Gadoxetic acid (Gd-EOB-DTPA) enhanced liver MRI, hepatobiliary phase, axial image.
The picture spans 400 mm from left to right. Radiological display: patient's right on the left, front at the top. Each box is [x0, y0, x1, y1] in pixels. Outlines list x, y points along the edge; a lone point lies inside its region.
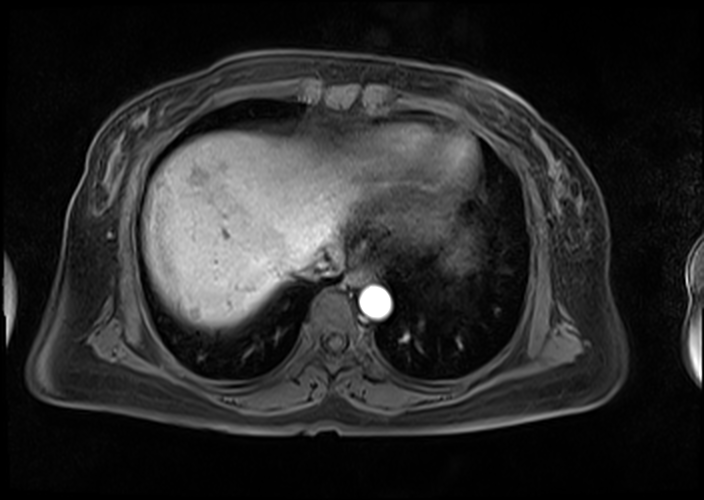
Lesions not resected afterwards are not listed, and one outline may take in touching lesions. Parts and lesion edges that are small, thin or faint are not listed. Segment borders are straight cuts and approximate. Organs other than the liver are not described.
Anatomy and findings:
- Segment II: [326, 168, 345, 235]
- Segment IV: outline 228,132 297,146 327,164 325,239 309,255 296,243 216,137
- Segment VII: outline 274,278 285,279 243,317 225,325 198,323 164,295
- Segment VIII: outline 212,136 219,140 309,257 287,277 162,293 146,261 150,192 160,168 178,150
- Liver lesion: [190, 308, 199, 321]; in segment VII; measuring 8 mm on this slice; hypointense to the surrounding liver